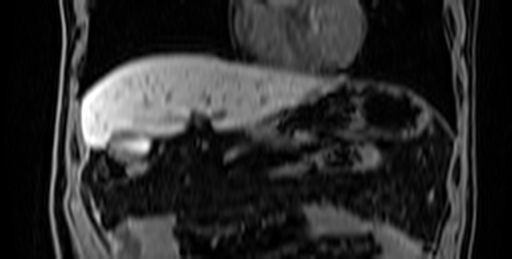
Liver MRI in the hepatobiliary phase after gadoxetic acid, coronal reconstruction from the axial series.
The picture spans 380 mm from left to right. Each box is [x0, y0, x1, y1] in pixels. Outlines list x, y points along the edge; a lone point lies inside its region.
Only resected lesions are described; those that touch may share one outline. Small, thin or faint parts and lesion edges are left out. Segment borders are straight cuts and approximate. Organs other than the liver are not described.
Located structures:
- Segment II (left lateral section, superior): outline 216,57 219,61 227,61 229,65 259,65 261,69 285,69 287,73 306,73 309,77 326,77 329,81 339,83 318,96 305,96 299,104 291,104 289,108 210,108 216,91
- Segment III (left lateral section, inferior): outline 210,109 278,109 279,112 273,112 271,116 257,120 255,124 245,124 243,128 214,128 214,114
- Segment IV (left medial section): outline 170,53 215,57 215,91 209,112 191,112 181,132 168,137 131,133 128,128 109,133 98,116 100,110 92,108 96,104 94,86 120,65
- Segment V (right anterior section, inferior): outline 82,121 100,121 101,122 103,128 107,130 109,134 104,145 87,145 86,144 84,140 84,134 82,132
- Segment VIII (right anterior section, superior): outline 91,89 95,90 95,95 91,98 95,104 93,104 91,108 99,110 97,114 99,120 82,120 82,102
No lesion that was later resected is cut by this slice.